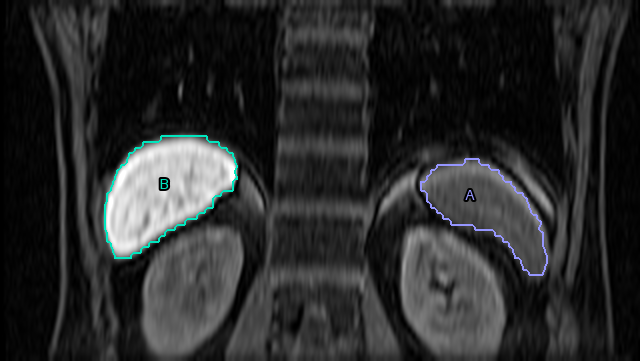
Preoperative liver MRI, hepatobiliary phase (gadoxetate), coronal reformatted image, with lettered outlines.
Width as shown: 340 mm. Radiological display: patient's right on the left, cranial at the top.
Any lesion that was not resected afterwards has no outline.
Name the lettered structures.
A: spleen
B: liver